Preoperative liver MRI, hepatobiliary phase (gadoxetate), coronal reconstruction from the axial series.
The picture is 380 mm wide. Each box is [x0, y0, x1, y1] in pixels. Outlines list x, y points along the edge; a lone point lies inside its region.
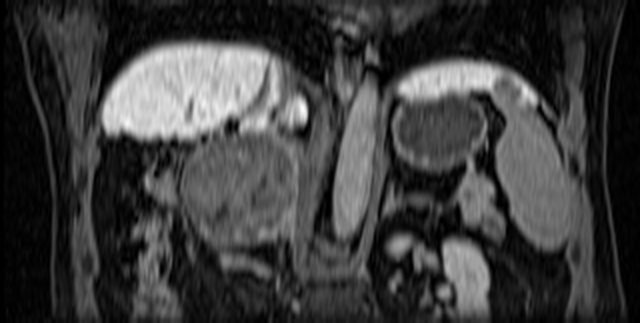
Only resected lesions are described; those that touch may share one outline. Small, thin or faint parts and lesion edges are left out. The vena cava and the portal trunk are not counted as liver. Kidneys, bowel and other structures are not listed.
The liver is seen at [104, 40, 311, 256] and [400, 61, 533, 105]. The spleen occupies [498, 106, 569, 246]. Liver lesion 1 is seen at [182, 121, 311, 256], 91 mm across on this slice, darker than the surrounding parenchyma. Liver lesion 2 occupies [486, 71, 525, 105], 25 mm across on this slice, hypointense to the surrounding liver.